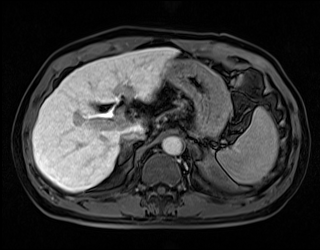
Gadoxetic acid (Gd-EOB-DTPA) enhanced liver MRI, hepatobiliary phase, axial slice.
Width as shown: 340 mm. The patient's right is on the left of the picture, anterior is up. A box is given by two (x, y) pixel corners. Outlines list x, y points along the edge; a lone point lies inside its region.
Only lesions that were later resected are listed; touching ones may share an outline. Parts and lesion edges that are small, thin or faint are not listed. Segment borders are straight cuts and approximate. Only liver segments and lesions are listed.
Segment 1: (122, 124)-(143, 132). Segment 3 lies at (119, 47)-(177, 99). Segment 4 is seen at outline (114, 56) (118, 56) (120, 59) (125, 80) (125, 83) (118, 85) (114, 90) (118, 97) (116, 101) (93, 101) (78, 89) (63, 80) (73, 71) (88, 63). Segment 7 is seen at (33, 137)-(118, 191). Segment 8: outline (63, 81) (91, 100) (91, 106) (98, 124) (107, 131) (116, 130) (121, 132) (119, 136) (33, 140) (33, 132) (43, 104).
This slice passes through no resected lesion.